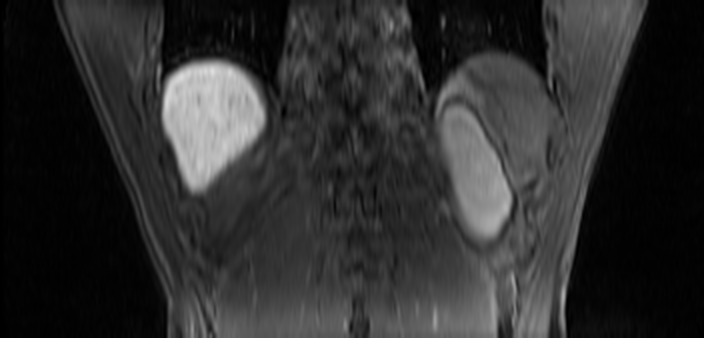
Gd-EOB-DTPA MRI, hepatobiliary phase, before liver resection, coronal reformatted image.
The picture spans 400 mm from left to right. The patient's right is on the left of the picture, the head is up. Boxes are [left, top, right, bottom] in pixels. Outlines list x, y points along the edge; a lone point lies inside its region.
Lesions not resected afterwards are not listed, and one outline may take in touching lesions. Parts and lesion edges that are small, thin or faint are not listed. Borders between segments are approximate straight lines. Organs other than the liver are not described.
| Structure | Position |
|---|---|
| segment VI (right posterior section, inferior) | [172, 148, 245, 194] |
| segment VII (right posterior section, superior) | [162, 58, 267, 147] |